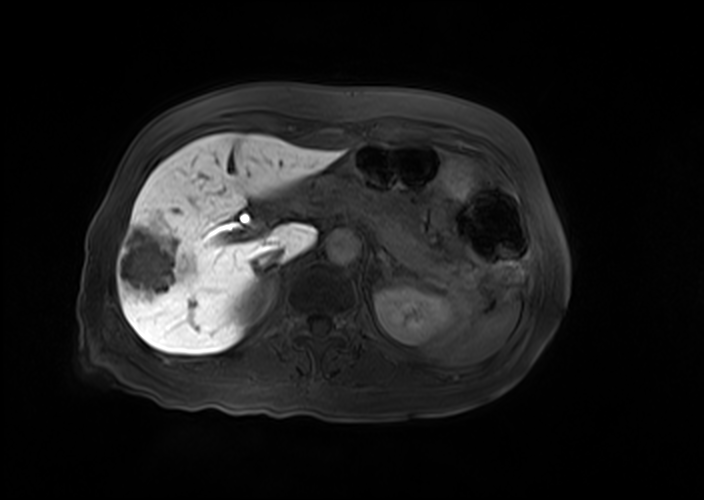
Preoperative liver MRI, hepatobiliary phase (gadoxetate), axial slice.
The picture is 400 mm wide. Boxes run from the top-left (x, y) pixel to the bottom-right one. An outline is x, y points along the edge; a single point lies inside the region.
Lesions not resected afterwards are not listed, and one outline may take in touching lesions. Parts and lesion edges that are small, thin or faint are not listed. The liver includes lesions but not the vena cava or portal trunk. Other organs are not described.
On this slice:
- Liver: (118, 132) to (345, 353)
- Spleen: outline 508,304 519,306 517,321 509,328 499,345 493,351 486,351 479,359 454,363 452,356 466,342 471,342 481,334 490,320 498,312 503,312
- Hepatic lesion: (120, 228) to (179, 297); 41 mm across on this slice; hypointense to the surrounding liver